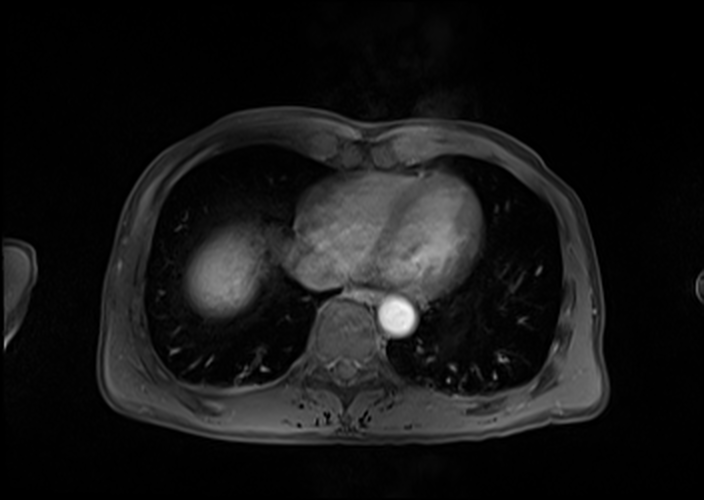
Gadoxetic acid (Gd-EOB-DTPA) enhanced liver MRI, hepatobiliary phase, transverse slice.
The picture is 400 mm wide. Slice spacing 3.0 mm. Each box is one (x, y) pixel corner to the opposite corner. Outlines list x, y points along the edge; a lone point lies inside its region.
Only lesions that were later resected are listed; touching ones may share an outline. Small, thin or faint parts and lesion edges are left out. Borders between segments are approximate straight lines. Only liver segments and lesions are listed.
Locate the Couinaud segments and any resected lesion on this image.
Segment VIII (right anterior section, superior) lies at outline 226,230 239,230 251,240 257,250 259,267 249,295 229,311 218,313 208,311 198,303 190,289 190,272 198,254 212,238.